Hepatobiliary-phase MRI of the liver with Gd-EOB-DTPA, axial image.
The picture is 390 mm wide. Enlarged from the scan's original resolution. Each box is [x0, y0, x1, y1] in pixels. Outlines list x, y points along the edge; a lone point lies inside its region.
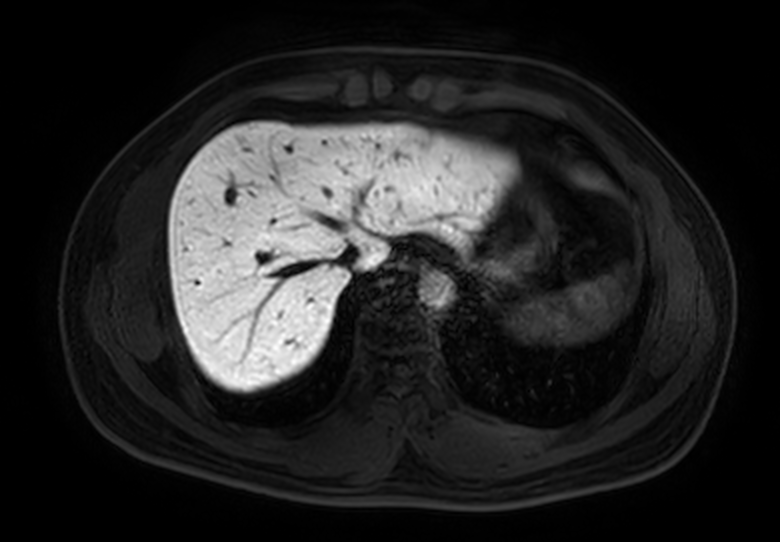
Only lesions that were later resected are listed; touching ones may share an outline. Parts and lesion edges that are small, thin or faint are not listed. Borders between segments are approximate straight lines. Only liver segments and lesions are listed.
Segment I (caudate lobe) occupies outline 366,236 373,236 381,240 387,246 389,250 387,259 383,263 374,265 371,269 356,269 354,271 352,266 354,262 358,261 358,256 356,255 356,250 352,246. Segment II (left lateral section, superior) is seen at outline 330,124 421,124 442,134 505,144 517,152 519,175 497,209 477,224 467,261 433,233 360,231 361,239 352,243 326,225 320,126. Segment IV (left medial section): outline 258,120 277,120 288,128 319,126 325,223 208,145 236,126. Segment VII (right posterior section, superior): outline 334,258 339,258 337,267 347,272 341,299 331,310 321,341 291,369 269,381 234,385 212,379 186,351 172,311 174,288. Segment VIII (right anterior section, superior): outline 206,146 353,245 333,259 170,289 168,204 182,170.